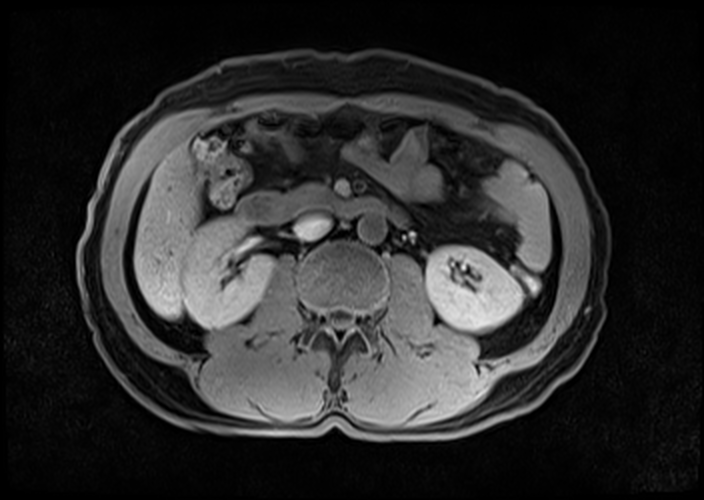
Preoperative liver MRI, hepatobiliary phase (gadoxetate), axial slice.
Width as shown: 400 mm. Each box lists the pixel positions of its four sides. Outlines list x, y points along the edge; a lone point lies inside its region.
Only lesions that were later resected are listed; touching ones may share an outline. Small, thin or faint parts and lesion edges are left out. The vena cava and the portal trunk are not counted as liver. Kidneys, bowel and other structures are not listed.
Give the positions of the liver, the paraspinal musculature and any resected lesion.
Liver: outline (182, 142) (191, 156) (191, 171) (199, 196) (199, 217) (189, 230) (189, 241) (179, 268) (179, 311) (175, 315) (162, 315) (148, 303) (140, 289) (134, 254) (140, 218) (154, 172). The right paraspinal musculature is seen at outline (272, 338) (287, 338) (296, 346) (327, 352) (329, 367) (317, 409) (301, 415) (274, 415) (266, 413) (257, 401) (248, 397) (255, 411) (240, 411) (214, 403) (202, 391) (198, 376) (206, 360) (236, 348) (259, 348). The left paraspinal musculature is seen at outline (380, 338) (388, 342) (397, 338) (418, 354) (447, 352) (469, 360) (481, 378) (475, 395) (451, 411) (421, 421) (418, 418) (431, 403) (403, 421) (370, 421) (354, 415) (346, 405) (344, 366) (352, 354) (367, 352).
No resected lesion lies on this slice.